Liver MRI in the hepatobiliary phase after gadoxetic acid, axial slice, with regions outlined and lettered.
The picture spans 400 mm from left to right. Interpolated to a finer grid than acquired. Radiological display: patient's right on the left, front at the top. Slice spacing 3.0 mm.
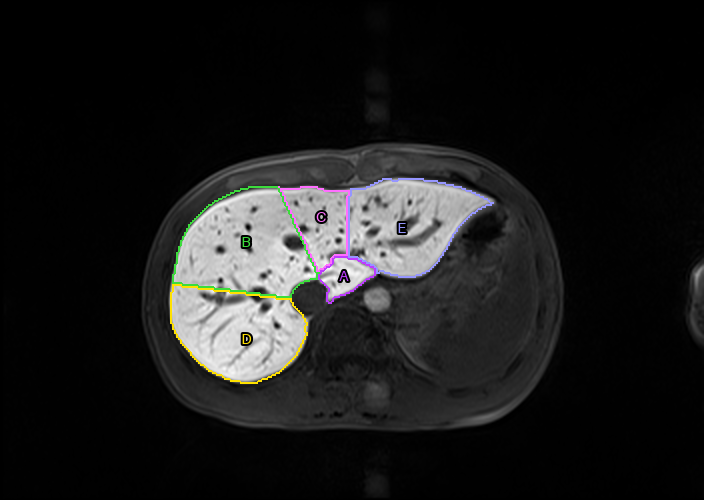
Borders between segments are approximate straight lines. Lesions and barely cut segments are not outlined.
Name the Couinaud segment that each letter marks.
A: segment I
B: segment VIII
C: segment IV
D: segment VII
E: segment II